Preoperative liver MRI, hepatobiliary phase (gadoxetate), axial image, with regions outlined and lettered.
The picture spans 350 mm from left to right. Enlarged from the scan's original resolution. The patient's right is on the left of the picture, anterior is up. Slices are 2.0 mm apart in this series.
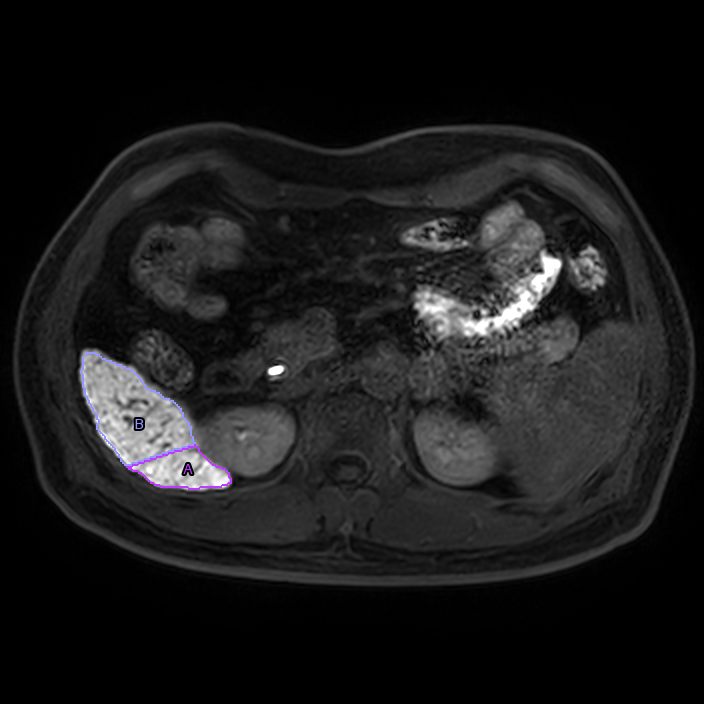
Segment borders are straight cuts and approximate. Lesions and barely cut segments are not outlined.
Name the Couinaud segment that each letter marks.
A: Couinaud segment VI
B: Couinaud segment V